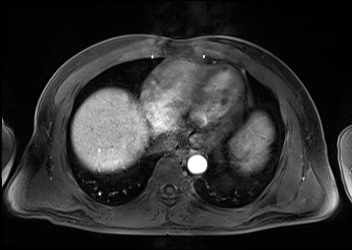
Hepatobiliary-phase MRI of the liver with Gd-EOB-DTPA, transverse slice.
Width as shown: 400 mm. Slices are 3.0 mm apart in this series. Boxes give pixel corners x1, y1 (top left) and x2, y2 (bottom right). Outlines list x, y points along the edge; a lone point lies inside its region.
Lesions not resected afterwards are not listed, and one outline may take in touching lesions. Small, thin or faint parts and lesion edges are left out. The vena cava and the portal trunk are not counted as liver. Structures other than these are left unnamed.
Liver: x1=72 y1=89 x2=145 y2=170.
This slice passes through no resected lesion.